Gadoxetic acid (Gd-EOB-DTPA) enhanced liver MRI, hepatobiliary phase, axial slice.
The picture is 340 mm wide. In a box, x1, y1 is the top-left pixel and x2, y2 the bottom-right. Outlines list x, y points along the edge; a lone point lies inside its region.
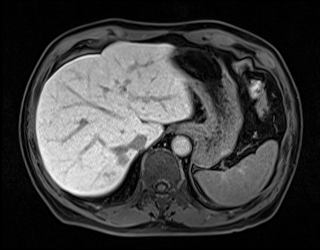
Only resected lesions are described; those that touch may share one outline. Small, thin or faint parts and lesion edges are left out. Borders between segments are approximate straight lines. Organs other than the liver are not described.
Findings:
- Couinaud segment I: (152, 131)
- Couinaud segment II: (161, 93)
- Couinaud segment IV: (104, 77)
- Couinaud segment VII: (83, 165)
- Couinaud segment VIII: (62, 111)
- Liver lesion 1: x1=103 y1=170 x2=115 y2=184; located in Couinaud segment VII; measuring 16 mm on this slice
- Liver lesion 2: x1=116 y1=153 x2=128 y2=167; in Couinaud segment VII; measuring 16 mm on this slice; darker than the surrounding parenchyma